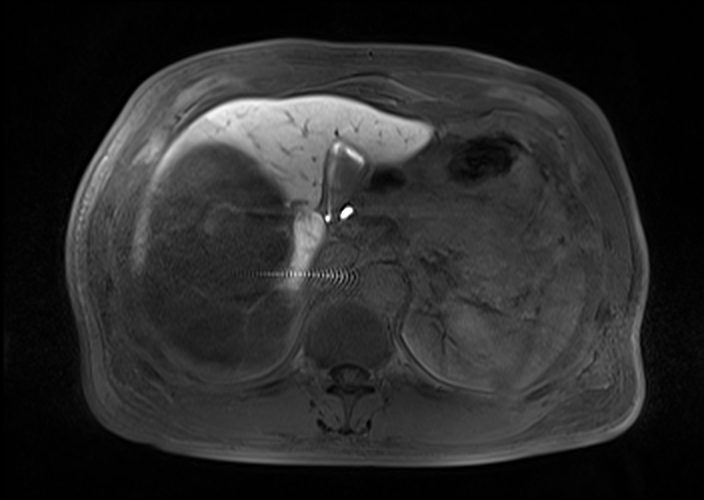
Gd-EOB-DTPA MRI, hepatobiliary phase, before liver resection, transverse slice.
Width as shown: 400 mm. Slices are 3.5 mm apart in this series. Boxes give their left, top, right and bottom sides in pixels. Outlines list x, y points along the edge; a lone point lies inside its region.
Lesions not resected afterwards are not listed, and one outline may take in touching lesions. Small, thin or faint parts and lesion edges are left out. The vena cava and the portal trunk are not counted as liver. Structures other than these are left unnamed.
The liver lies at outline (304, 96) (343, 96) (384, 114) (417, 118) (431, 128) (433, 139) (401, 161) (378, 161) (347, 137) (338, 137) (327, 146) (315, 208) (323, 237) (303, 282) (303, 309) (291, 349) (279, 365) (253, 379) (194, 379) (178, 371) (146, 339) (134, 309) (130, 248) (146, 186) (166, 150) (208, 110) (242, 98). The spleen is seen at outline (570, 278) (577, 278) (579, 284) (579, 305) (577, 313) (573, 314) (571, 329) (565, 334) (553, 361) (535, 379) (522, 381) (520, 366) (528, 357) (532, 342) (536, 341) (540, 318) (552, 305) (556, 290). Hepatic lesion: outline (196, 136) (235, 142) (253, 152) (287, 184) (297, 204) (291, 287) (299, 309) (291, 328) (291, 345) (279, 365) (259, 375) (214, 379) (194, 373) (181, 353) (154, 339) (134, 291) (130, 248) (142, 233) (146, 192) (180, 144), longest diameter 141 mm here, hypointense to the surrounding liver.